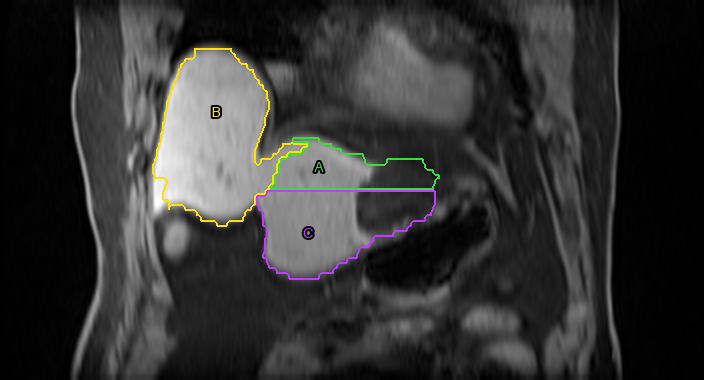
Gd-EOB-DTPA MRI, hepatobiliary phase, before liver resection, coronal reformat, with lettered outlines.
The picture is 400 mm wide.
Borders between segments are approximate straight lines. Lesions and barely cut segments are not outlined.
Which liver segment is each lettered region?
A: S2
B: S4
C: S3